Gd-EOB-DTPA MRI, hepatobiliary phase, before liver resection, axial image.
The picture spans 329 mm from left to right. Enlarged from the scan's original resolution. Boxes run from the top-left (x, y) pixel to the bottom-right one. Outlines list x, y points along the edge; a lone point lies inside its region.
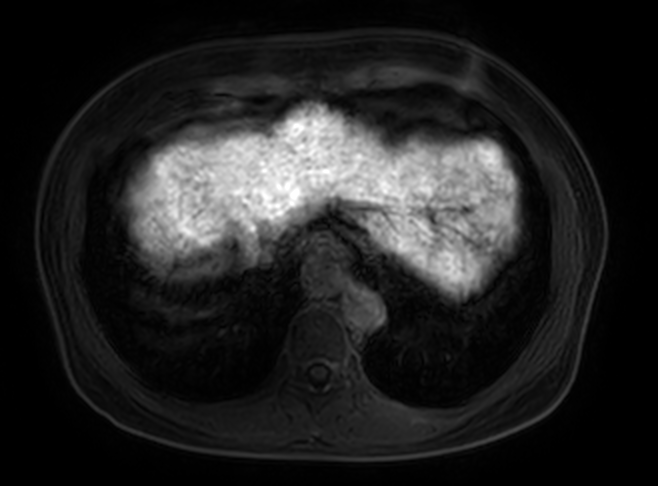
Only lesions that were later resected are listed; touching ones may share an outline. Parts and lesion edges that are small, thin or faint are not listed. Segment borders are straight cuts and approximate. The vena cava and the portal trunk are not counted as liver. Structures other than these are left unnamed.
Liver: outline 298,104 329,106 375,126 394,144 416,132 499,142 509,154 519,184 515,241 501,271 475,291 444,291 419,265 382,245 363,223 339,211 308,215 271,245 249,255 226,255 201,271 170,271 140,253 120,223 122,184 126,174 150,150 204,124 275,122 288,108.